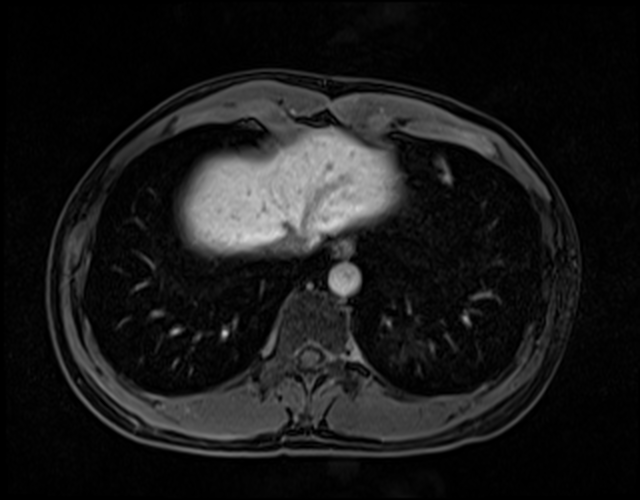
Hepatobiliary-phase MRI of the liver with Gd-EOB-DTPA, axial image.
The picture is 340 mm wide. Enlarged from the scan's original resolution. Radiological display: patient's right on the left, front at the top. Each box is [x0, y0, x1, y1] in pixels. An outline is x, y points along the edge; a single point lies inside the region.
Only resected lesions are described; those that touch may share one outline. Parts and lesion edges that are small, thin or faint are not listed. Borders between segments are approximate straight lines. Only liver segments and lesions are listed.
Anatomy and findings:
- Segment II: (347, 181)
- Segment IV: (281, 185)
- Segment VIII: (219, 212)